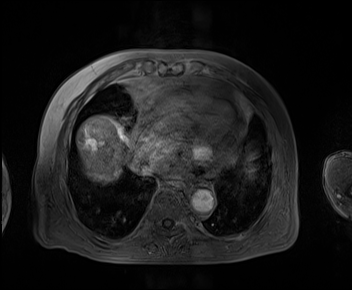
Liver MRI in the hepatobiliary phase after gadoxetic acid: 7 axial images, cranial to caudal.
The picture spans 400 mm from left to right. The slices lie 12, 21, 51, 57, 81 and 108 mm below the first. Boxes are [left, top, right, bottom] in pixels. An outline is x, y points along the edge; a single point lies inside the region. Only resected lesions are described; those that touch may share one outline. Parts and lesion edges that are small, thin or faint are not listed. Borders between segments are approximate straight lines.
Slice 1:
Shows segment 8. Lesion at [78, 117, 129, 174], located in segment 8, measuring 67 mm on this slice.
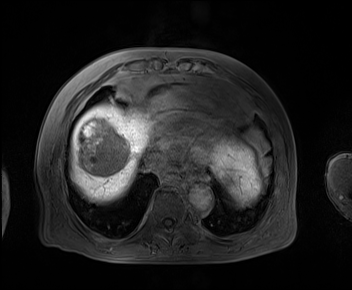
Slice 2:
Shows segments 2, 4, 7 and 8. Lesion at [77, 116, 130, 178], located in segment 8, longest diameter 73 mm here, hypointense to the surrounding liver.
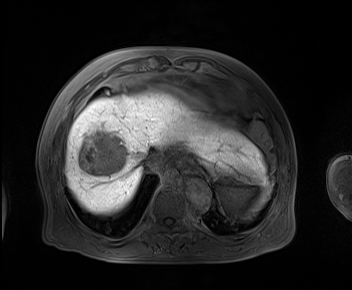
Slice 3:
Shows segments 2, 4, 7 and 8. Lesion at [78, 130, 127, 176], lying in segment 8, measuring 62 mm on this slice, darker than the surrounding parenchyma.
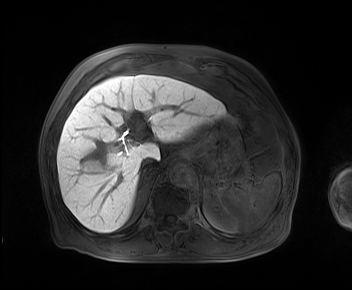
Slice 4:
Shows segments 1, 2, 4, 7 and 8. Lesion at [84, 146, 108, 169], in segment 8, 31 mm across on this slice, hypointense relative to the liver.
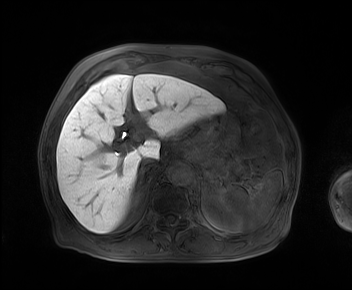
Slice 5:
Shows segments 1, 3, 4, 7 and 8.
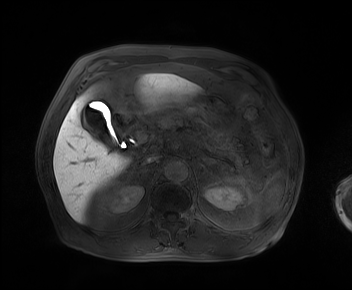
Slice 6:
Shows segments 3, 4, 5 and 6.
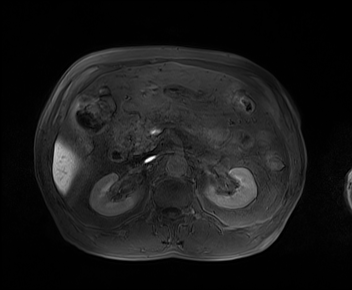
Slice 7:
Shows the liver.
Impression: lesion in segment 8, up to 73 mm across; later resected. Histology of the resected specimen: hepatocellular carcinoma.